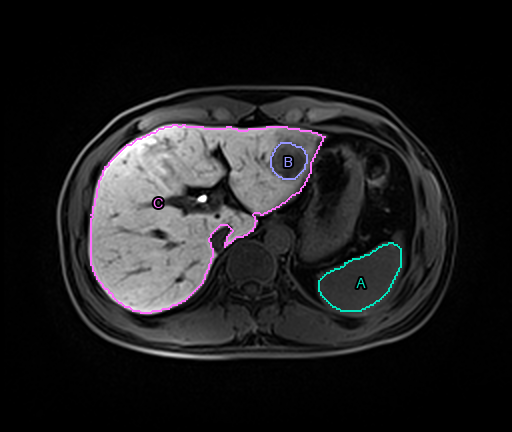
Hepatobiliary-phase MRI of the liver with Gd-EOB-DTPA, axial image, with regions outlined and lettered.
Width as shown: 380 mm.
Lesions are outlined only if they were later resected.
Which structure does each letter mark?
A: spleen
B: lesion (later resected)
C: liver